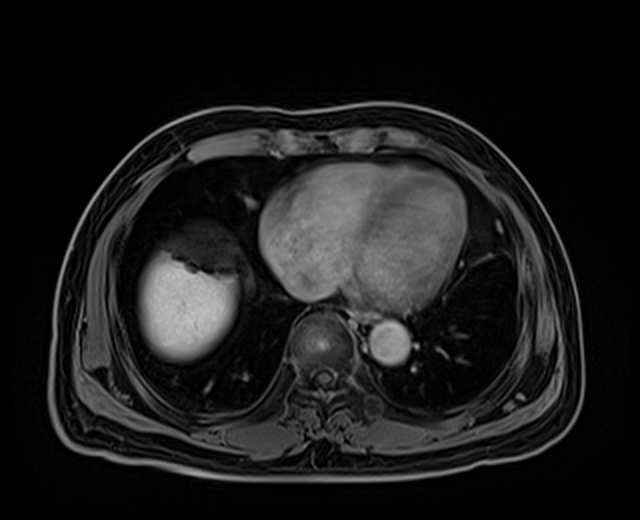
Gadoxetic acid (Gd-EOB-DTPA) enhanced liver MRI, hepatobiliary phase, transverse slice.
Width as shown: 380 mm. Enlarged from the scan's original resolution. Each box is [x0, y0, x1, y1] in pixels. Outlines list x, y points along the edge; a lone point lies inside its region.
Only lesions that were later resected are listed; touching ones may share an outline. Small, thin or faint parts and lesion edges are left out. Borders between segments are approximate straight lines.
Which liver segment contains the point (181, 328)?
Segment VII.
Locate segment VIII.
Outline 160,260 177,262 192,274 201,272 227,285 144,309 144,284 150,268.
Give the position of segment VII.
Outline 222,286 229,286 229,319 203,349 185,357 176,357 156,347 146,331 146,308.
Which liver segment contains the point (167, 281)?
Segment VIII.
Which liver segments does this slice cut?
Segments VII and VIII.